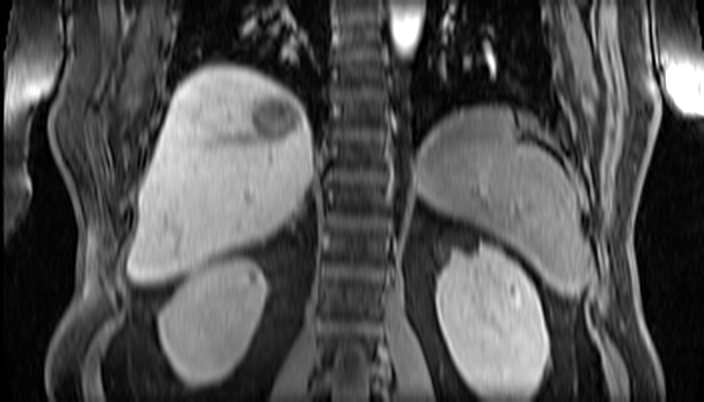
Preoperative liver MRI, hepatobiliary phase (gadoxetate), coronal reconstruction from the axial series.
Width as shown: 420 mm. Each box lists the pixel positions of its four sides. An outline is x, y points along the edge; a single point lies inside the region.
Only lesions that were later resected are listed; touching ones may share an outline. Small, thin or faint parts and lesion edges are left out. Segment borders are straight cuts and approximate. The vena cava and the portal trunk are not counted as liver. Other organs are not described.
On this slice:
- Liver: outline (205, 70) (238, 70) (240, 75) (254, 75) (256, 80) (266, 80) (282, 90) (305, 121) (313, 174) (307, 177) (297, 204) (281, 224) (260, 240) (217, 250) (167, 280) (134, 280) (128, 270) (128, 257) (140, 214) (138, 192) (156, 154) (176, 91)
- Spleen: outline (470, 111) (491, 111) (507, 121) (521, 146) (536, 146) (555, 162) (583, 247) (579, 254) (587, 275) (579, 277) (579, 295) (560, 295) (490, 225) (474, 215) (439, 210) (418, 189) (418, 162) (428, 142) (446, 121)
- Focal liver lesion: outline (258, 101) (291, 101) (293, 106) (297, 106) (299, 119) (287, 126) (288, 135) (252, 134) (254, 126) (250, 119) (250, 111); lying in segment VII; 32 mm across on this slice; hypointense relative to the liver